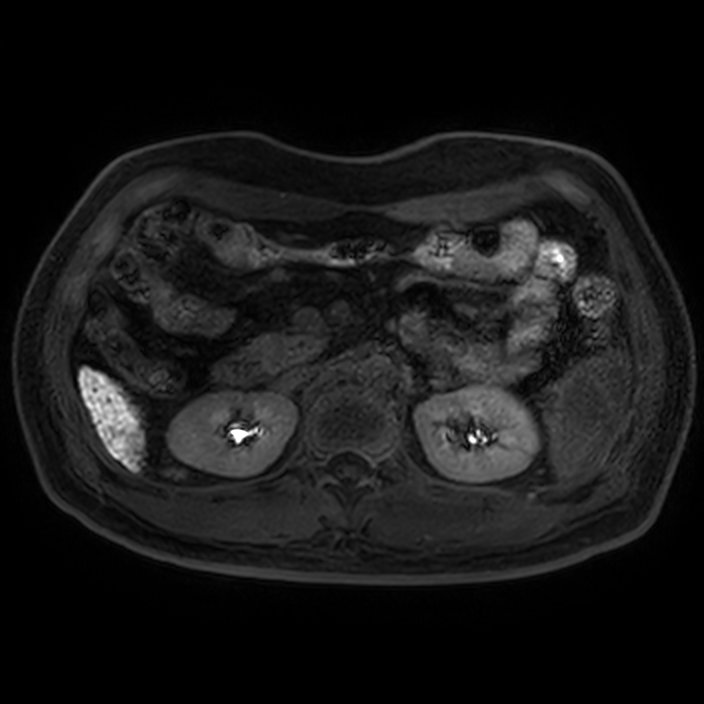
Liver MRI in the hepatobiliary phase after gadoxetic acid, axial slice.
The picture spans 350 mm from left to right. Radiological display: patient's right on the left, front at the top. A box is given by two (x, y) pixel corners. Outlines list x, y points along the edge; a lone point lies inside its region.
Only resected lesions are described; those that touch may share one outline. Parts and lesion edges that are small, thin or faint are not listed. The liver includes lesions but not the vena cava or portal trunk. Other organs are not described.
Anatomy and findings:
- Liver: outline (84, 364) (117, 382) (125, 403) (137, 416) (145, 432) (145, 455) (137, 473) (126, 469) (110, 455) (108, 446) (92, 421) (90, 406) (82, 395) (80, 385)
- Spleen: (550, 354)-(623, 473)
- Right back muscle group (paraspinal): (128, 484)-(345, 539)
- Left back muscle group (paraspinal): (354, 488)-(559, 545)